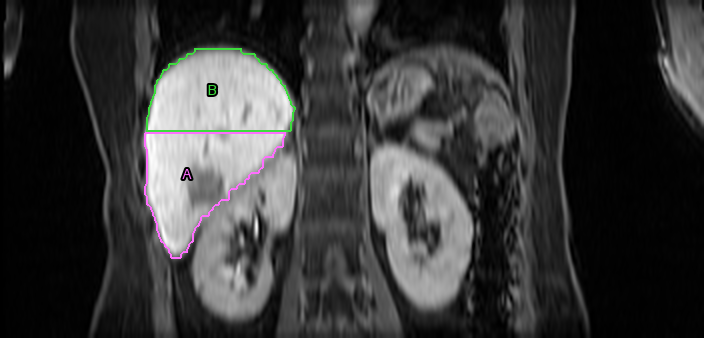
Liver MRI in the hepatobiliary phase after gadoxetic acid, coronal reformatted image, with regions outlined and lettered.
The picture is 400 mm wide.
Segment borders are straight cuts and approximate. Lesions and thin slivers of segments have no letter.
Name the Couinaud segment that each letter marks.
A: segment 6
B: segment 7